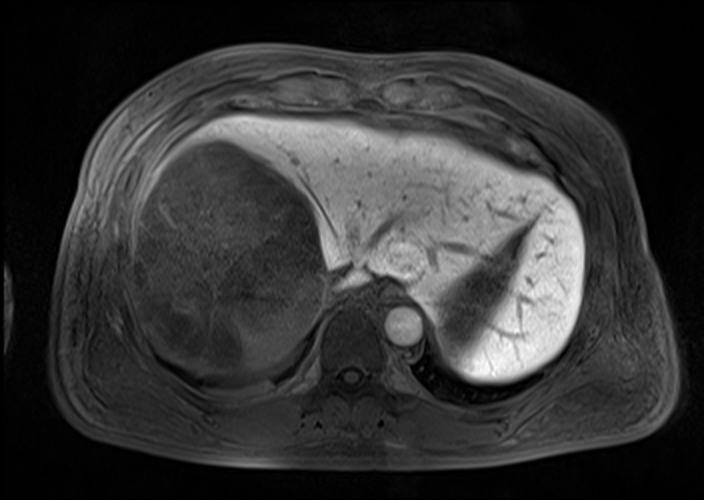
Preoperative liver MRI, hepatobiliary phase (gadoxetate), axial image.
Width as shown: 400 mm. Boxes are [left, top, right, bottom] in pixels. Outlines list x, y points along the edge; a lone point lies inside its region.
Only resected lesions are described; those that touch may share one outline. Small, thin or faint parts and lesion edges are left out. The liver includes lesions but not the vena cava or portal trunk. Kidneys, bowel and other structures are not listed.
The liver occupies [130, 114, 583, 381]. Liver lesion: [130, 138, 327, 379], measuring 138 mm on this slice, darker than the surrounding parenchyma.